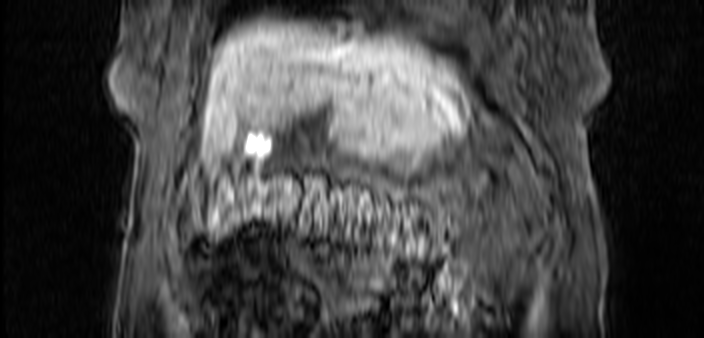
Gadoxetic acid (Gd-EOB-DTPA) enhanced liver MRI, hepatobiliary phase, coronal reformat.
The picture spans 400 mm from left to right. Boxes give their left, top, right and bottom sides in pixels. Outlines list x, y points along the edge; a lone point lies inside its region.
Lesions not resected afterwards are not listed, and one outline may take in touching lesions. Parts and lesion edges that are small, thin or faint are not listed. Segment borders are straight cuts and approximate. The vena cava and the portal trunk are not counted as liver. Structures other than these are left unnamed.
The liver is seen at left=202, top=21, right=469, bottom=173.
No resected lesion lies on this slice.